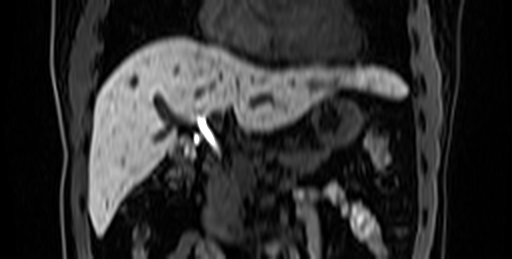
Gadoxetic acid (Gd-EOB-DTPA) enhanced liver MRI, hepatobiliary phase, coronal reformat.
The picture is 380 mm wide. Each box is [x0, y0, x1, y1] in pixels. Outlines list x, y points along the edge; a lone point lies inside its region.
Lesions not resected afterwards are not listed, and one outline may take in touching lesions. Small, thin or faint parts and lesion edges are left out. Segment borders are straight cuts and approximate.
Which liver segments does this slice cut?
Segments II, III, IV, V and VIII.
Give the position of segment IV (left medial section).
Outline 206,45 213,45 221,53 227,53 227,108 213,108 211,112 218,113 219,116 213,116 211,120 204,120 202,49.
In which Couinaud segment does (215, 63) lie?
Segment IV (left medial section).